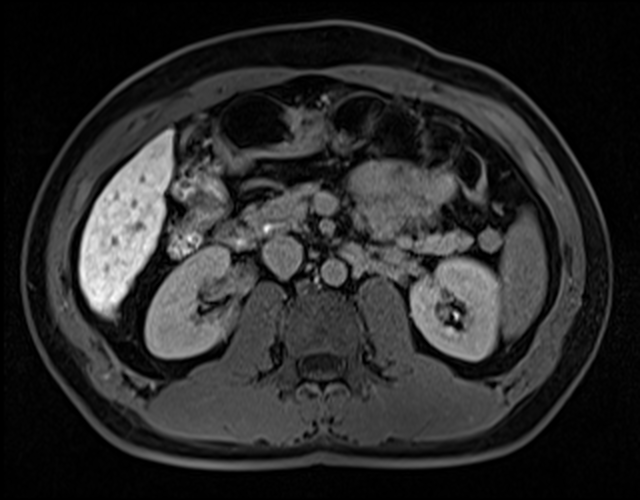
Gd-EOB-DTPA MRI, hepatobiliary phase, before liver resection, transverse slice.
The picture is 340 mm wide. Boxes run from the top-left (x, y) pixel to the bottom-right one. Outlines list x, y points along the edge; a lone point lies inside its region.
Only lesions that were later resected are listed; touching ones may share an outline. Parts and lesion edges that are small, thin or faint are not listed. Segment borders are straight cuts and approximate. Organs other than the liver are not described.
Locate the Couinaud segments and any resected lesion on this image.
Segment V occupies (86, 132) to (173, 231). Segment VI is seen at (80, 230) to (157, 313).